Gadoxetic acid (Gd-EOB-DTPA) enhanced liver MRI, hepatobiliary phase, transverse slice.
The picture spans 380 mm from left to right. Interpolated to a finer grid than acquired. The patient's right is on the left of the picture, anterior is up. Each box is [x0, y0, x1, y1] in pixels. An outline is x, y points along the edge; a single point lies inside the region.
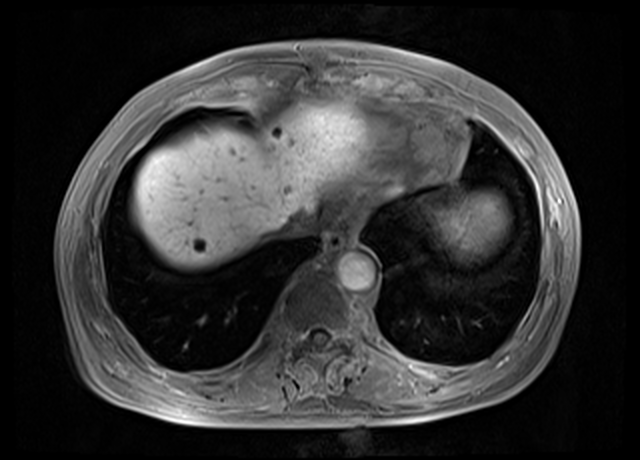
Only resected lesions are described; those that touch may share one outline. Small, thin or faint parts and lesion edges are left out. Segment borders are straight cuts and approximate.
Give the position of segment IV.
Outline 218,128 254,138 264,134 281,136 299,202 295,211 287,217 278,213 182,145 190,136.
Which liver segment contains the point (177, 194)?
Segment VIII.
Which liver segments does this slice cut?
Segments II, IV, VII and VIII.
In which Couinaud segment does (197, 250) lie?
Segment VII.